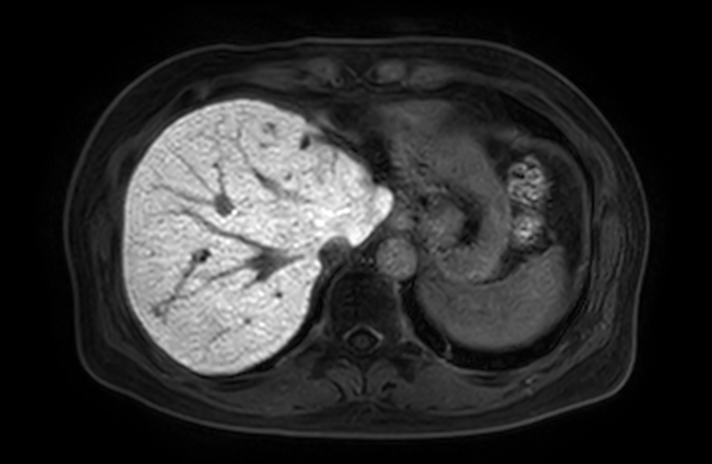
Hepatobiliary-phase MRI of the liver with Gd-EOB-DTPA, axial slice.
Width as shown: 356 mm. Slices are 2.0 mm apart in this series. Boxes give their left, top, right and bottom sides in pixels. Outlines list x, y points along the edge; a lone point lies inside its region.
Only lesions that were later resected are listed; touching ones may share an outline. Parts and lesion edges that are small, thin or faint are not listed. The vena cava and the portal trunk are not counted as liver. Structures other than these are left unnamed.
Liver: left=124, top=100, right=391, bottom=373. The spleen is seen at left=422, top=246, right=565, bottom=345.
No lesion that was later resected is cut by this slice.